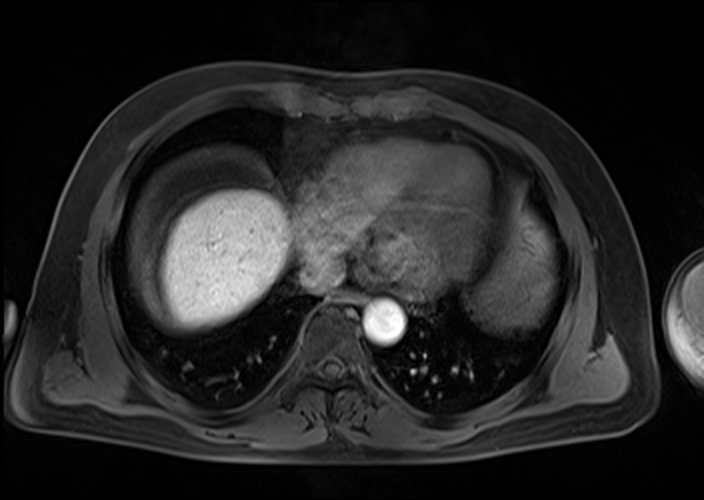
Gadoxetic acid (Gd-EOB-DTPA) enhanced liver MRI, hepatobiliary phase, axial slice.
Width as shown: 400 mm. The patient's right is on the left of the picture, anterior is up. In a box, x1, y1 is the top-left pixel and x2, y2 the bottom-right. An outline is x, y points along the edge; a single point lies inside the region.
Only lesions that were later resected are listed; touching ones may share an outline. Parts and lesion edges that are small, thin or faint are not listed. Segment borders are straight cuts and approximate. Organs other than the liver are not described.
Segment IV lies at outline 252,192 257,192 269,198 285,218 285,227 287,228 285,243. Segment VII lies at outline 168,298 257,299 248,303 245,309 238,311 227,319 210,321 199,327 188,327 180,323 172,315 172,308 168,305. Segment VIII is seen at outline 222,190 251,190 281,241 287,244 283,267 261,297 168,297 164,287 164,252 178,220 196,202.
No resected lesion lies on this slice.